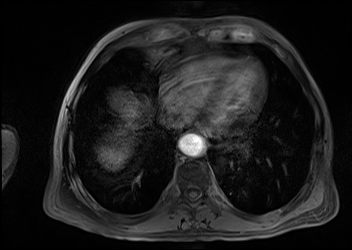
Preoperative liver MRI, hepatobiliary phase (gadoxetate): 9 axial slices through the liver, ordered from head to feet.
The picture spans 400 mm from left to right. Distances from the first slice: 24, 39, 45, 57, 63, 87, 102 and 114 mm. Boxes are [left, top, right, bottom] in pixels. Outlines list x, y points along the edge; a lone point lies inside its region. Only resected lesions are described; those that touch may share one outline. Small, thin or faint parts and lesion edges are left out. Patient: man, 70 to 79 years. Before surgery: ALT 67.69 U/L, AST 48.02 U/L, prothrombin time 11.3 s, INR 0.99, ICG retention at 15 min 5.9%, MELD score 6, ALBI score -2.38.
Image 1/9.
Shows the liver.
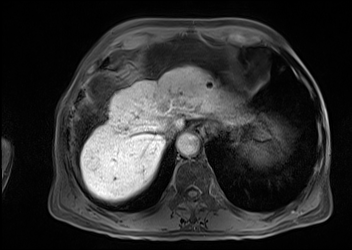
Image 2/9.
Shows the liver.
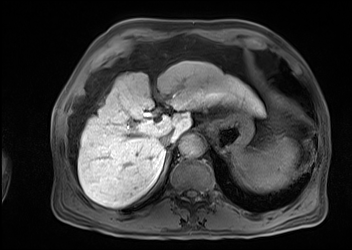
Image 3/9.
Shows the liver.
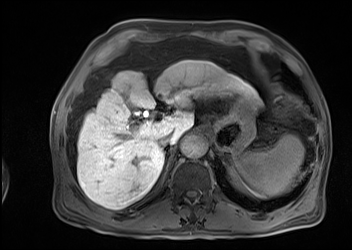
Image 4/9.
Shows the liver.
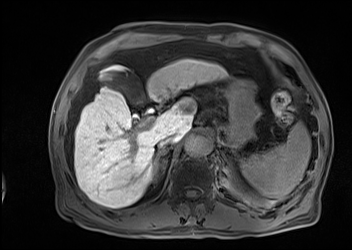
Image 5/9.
Shows the liver. Focal liver lesion at [177, 97, 197, 115], measuring 25 mm on this slice, darker than the surrounding parenchyma.
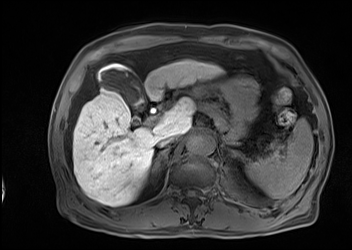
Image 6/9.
Shows the liver.
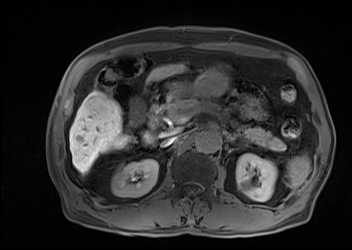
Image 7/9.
Shows the liver.
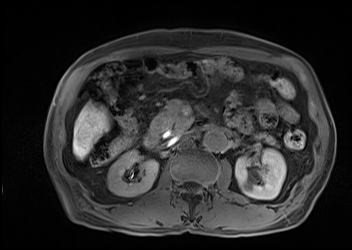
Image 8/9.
Shows the liver.
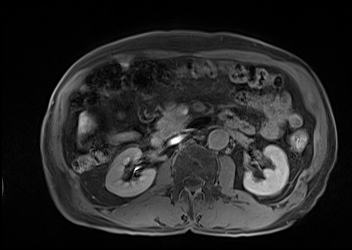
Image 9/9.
Shows the liver.
Impression: focal liver lesion, up to 25 mm across; later resected. Pathology after resection: hepatocellular carcinoma.
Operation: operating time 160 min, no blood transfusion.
No post-hepatectomy liver failure of grade B or C was recorded.